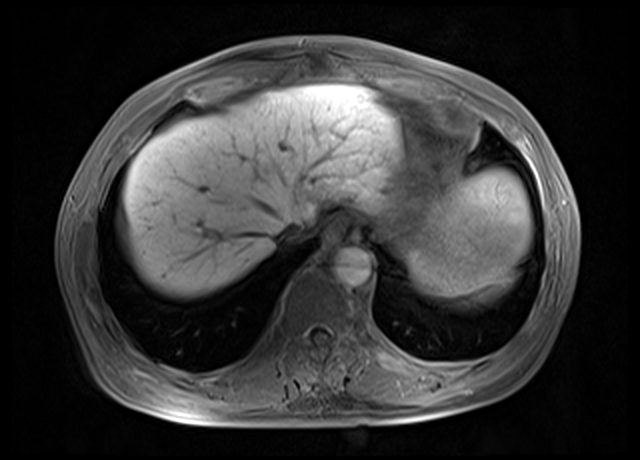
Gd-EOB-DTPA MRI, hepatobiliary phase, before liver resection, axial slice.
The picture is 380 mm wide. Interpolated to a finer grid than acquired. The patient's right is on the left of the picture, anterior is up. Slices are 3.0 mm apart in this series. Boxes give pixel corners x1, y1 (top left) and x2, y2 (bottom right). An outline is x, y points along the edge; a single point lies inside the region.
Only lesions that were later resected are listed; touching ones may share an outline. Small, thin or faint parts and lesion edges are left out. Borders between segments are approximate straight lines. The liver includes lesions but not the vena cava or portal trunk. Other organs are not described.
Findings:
- Liver: x1=124 y1=84 x2=403 y2=295
- Spleen: outline 496,284 513,285 509,291 502,293 493,301 477,309 446,309 442,305 442,302 453,302 454,300 469,298 474,294 485,292
This slice passes through no resected lesion.